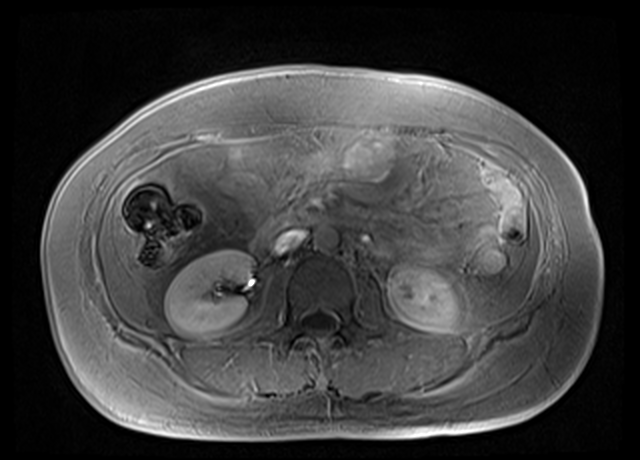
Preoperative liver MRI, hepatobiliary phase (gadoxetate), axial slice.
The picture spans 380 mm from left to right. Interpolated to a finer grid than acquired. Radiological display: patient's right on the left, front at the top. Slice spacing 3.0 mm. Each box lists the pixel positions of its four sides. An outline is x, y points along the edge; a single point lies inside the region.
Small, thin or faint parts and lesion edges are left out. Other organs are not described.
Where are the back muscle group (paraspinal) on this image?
The right back muscle group (paraspinal) lies at left=182, top=342, right=311, bottom=393. The left back muscle group (paraspinal) occupies left=330, top=340, right=463, bottom=399.